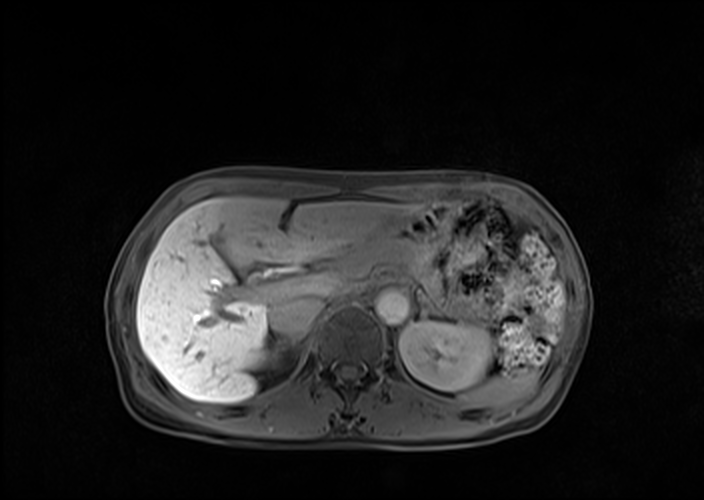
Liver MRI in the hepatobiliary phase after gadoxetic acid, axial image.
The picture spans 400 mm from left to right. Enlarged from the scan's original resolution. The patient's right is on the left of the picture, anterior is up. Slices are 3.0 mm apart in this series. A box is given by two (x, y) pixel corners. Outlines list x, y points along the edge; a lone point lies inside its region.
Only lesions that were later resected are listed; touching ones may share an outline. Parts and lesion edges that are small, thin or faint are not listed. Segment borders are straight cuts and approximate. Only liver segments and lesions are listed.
Segment III is seen at outline (318, 202) (417, 205) (409, 213) (355, 243) (348, 243) (337, 251) (319, 257) (292, 263) (292, 238) (288, 233) (292, 216) (300, 204). Segment IV lies at outline (218, 198) (265, 198) (287, 202) (289, 205) (281, 214) (279, 227) (291, 238) (291, 263) (262, 261) (244, 253) (225, 237) (216, 239) (194, 208) (200, 202). Segment V occupies outline (186, 208) (193, 208) (211, 232) (213, 251) (235, 274) (243, 295) (265, 306) (265, 331) (158, 371) (144, 353) (138, 337) (138, 290) (158, 238). Segment VI: outline (262, 332) (265, 332) (265, 351) (245, 372) (255, 380) (257, 395) (241, 403) (192, 401) (168, 383) (162, 373) (166, 368).
This slice passes through no resected lesion.